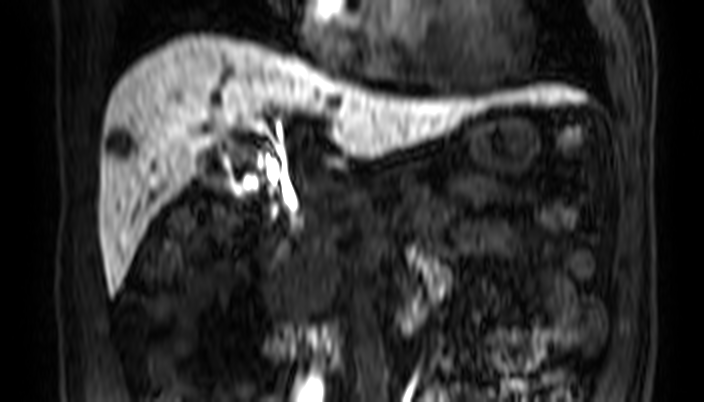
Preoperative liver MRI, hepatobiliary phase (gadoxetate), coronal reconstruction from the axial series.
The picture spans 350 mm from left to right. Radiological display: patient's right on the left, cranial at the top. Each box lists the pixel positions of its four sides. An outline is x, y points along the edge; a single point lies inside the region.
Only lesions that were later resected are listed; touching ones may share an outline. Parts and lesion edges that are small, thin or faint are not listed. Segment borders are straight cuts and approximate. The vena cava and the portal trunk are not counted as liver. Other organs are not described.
The liver occupies outline (187, 32) (250, 40) (372, 96) (430, 101) (511, 88) (580, 88) (585, 99) (496, 104) (376, 156) (349, 156) (332, 139) (330, 113) (301, 108) (268, 108) (231, 125) (246, 132) (202, 132) (205, 147) (195, 149) (191, 195) (165, 196) (155, 206) (149, 222) (155, 227) (145, 230) (112, 292) (102, 244) (100, 159) (110, 97) (139, 60). The liver lesion occupies outline (112, 121) (123, 121) (125, 125) (131, 125) (129, 131) (137, 141) (139, 151) (134, 152) (126, 164) (113, 160) (104, 147), located in segment V, partly also segment VIII, longest diameter 23 mm here, hypointense to the surrounding liver.